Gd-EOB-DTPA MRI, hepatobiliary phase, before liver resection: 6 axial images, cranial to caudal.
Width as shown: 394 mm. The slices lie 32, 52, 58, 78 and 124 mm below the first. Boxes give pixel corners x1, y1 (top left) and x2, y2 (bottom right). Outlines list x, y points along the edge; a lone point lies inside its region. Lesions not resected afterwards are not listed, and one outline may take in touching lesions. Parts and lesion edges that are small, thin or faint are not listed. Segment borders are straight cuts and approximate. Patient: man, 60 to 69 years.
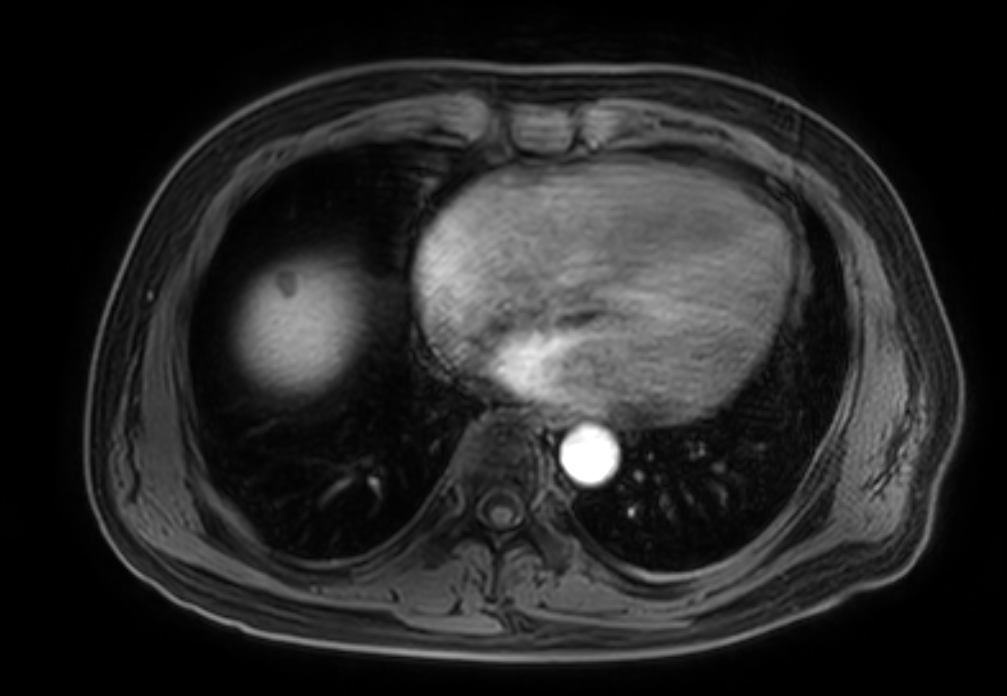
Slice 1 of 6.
Shows segments IV and VIII.
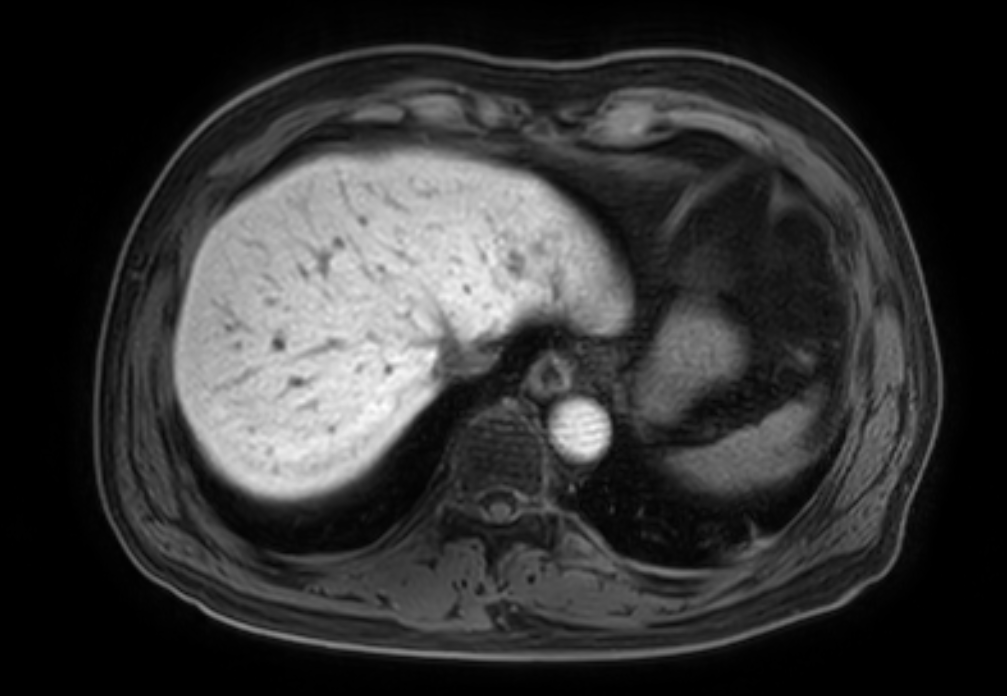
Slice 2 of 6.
Shows segments II, IV, VII and VIII.
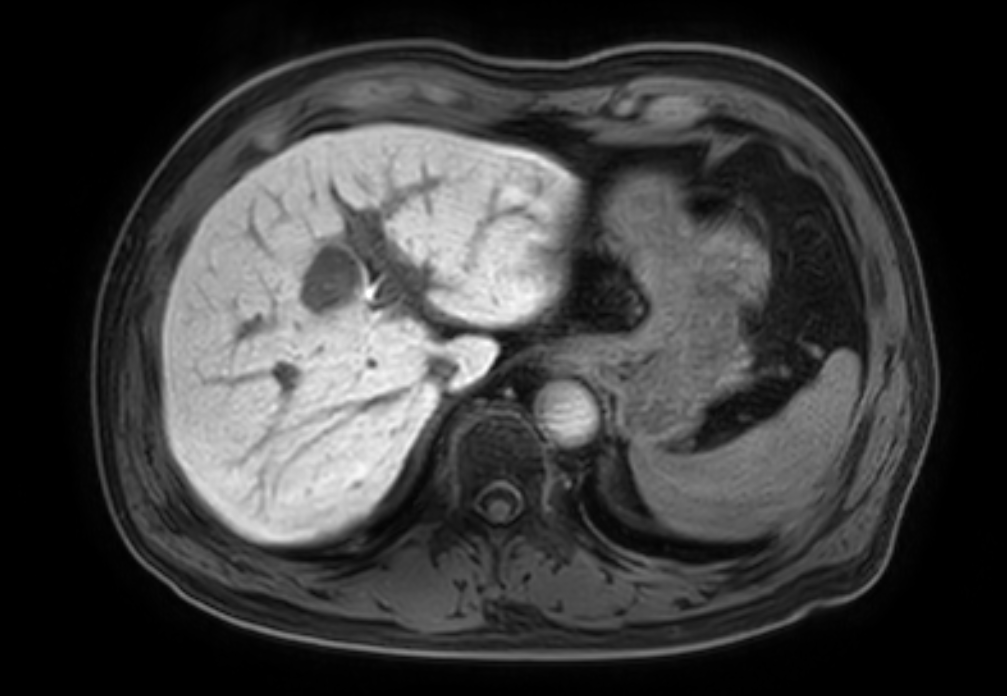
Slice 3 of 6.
Shows segments I, III, IV, VII and VIII. Focal liver lesion at x1=301 y1=242 x2=362 y2=313, in segment IV, measuring 30 mm on this slice, hypointense relative to the liver.
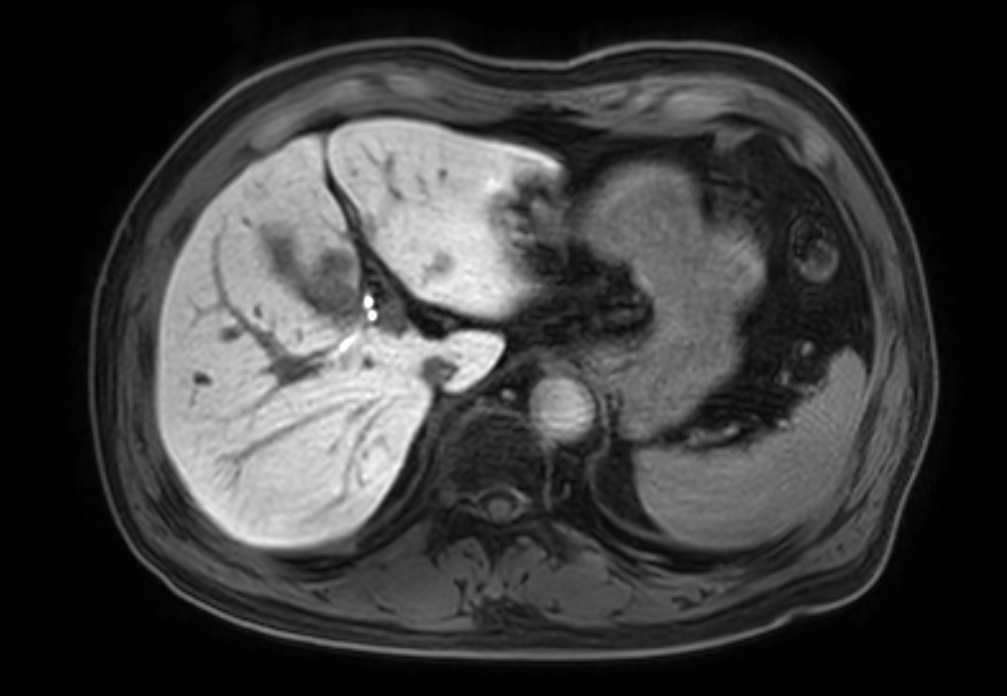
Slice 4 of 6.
Shows segments I, III, IV, VII and VIII. Focal liver lesion at x1=307 y1=251 x2=355 y2=308, in segment IV, 24 mm across on this slice, hypointense to the surrounding liver.
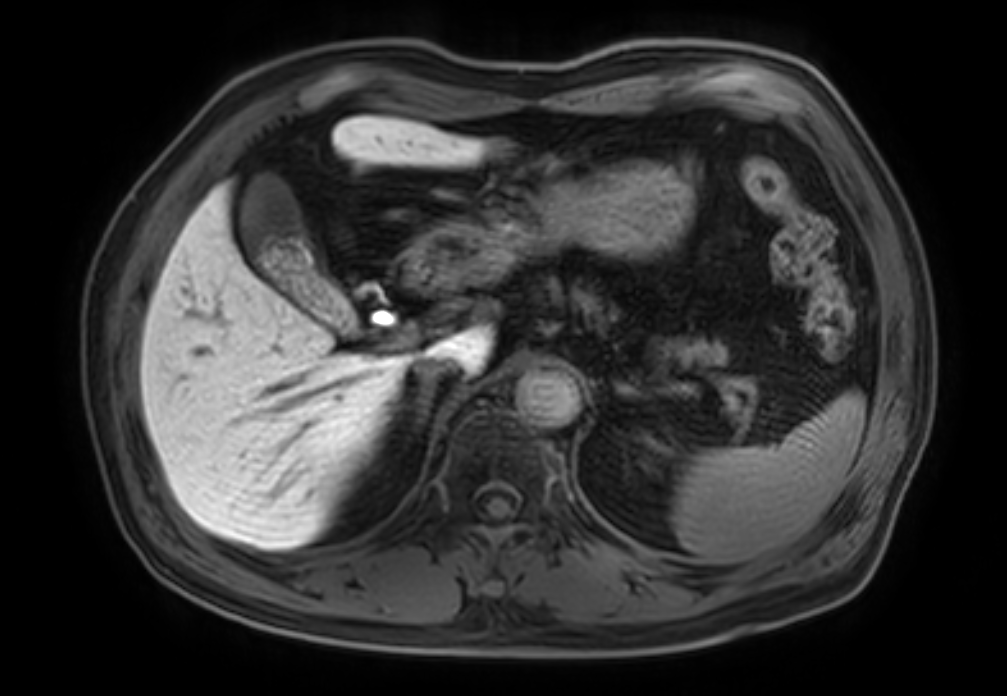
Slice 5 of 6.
Shows segments I, III, IV, V and VI.
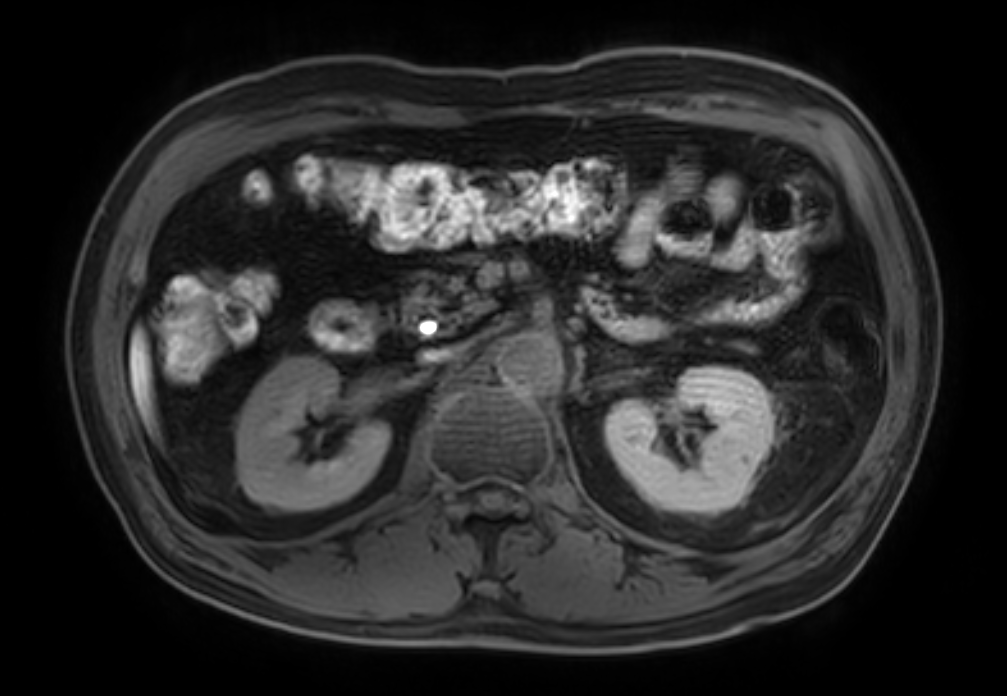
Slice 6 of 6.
Shows the liver.
Overall: focal liver lesion in segment IV, up to 30 mm across; later resected. Histology of the resected specimen: hepatocellular carcinoma with intrahepatic cholangiocarcinoma. Pathology of the surrounding liver: fibrosis or cirrhosis.